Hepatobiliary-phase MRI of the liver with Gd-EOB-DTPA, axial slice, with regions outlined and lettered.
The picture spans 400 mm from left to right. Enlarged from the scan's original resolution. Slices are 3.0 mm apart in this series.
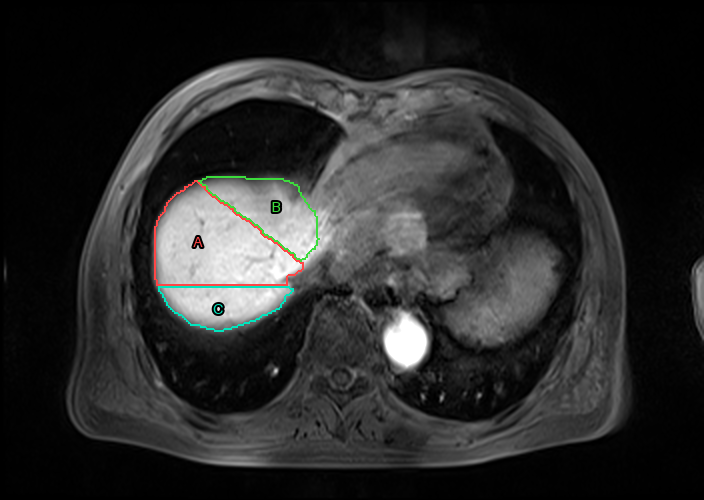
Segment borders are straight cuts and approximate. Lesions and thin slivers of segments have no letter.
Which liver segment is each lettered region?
A: segment 8
B: segment 4
C: segment 7